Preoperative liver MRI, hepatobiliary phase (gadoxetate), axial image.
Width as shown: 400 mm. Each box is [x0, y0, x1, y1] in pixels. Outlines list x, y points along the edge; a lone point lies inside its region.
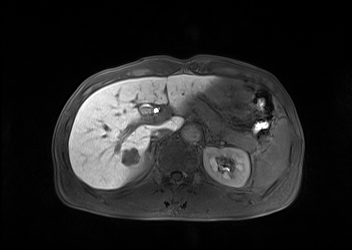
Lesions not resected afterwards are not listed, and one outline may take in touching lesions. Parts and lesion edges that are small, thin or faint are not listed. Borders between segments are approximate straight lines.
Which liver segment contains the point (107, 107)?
Couinaud segment VIII.
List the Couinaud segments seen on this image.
Couinaud segments I, III, IV, VII and VIII.
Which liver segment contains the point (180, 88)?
Couinaud segment III.
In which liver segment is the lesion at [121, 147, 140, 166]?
Couinaud segment VII.
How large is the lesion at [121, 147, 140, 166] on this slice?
About 24 mm.
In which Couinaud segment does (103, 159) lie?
Couinaud segment VII.
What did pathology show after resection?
Hepatocellular carcinoma.